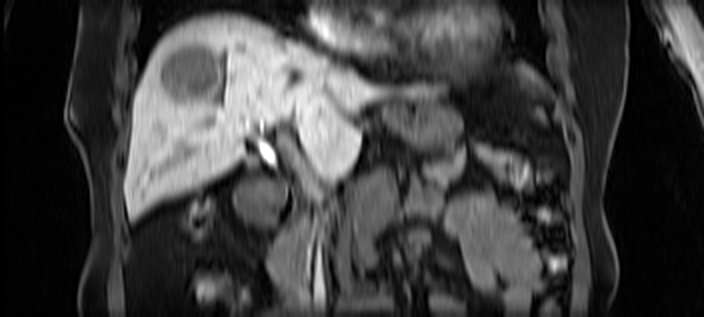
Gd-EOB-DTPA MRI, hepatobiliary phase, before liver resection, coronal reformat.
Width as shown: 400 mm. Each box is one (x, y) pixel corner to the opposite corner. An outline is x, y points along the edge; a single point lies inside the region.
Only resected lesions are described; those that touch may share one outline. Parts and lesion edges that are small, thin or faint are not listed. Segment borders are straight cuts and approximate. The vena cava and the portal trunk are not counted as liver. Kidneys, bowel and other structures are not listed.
Liver: box (124, 11) to (379, 216) and point (418, 92). The focal liver lesion lies at (158, 37) to (219, 105), located in segment VIII, measuring 42 mm on this slice, hypointense relative to the liver.